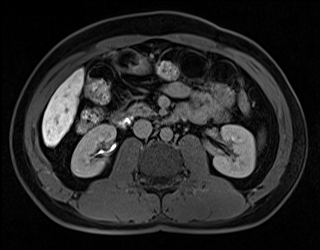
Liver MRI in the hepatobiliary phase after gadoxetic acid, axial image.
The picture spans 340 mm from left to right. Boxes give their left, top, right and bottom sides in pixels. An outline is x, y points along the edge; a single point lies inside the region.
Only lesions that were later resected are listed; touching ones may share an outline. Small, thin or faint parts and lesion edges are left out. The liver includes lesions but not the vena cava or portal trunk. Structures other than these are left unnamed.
The liver occupies outline (79, 69) (82, 69) (83, 71) (83, 79) (77, 95) (75, 111) (71, 122) (54, 145) (48, 145) (44, 140) (42, 131) (45, 111) (56, 90). The right back muscle group (paraspinal) is seen at left=79, top=189, right=157, bottom=222. The left back muscle group (paraspinal) lies at left=165, top=189, right=243, bottom=220.